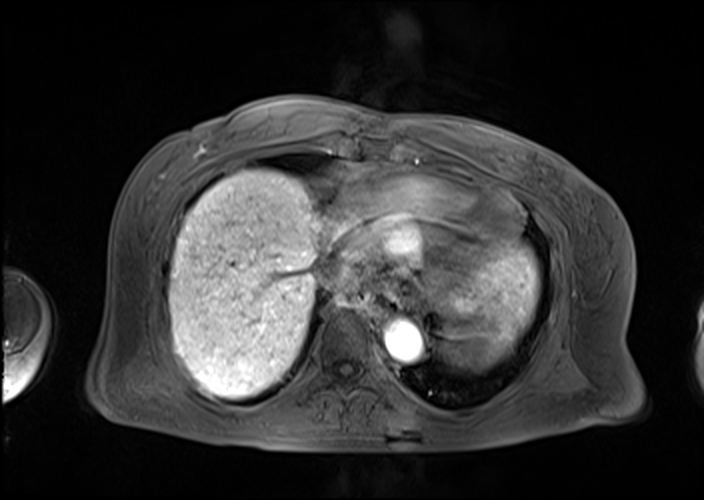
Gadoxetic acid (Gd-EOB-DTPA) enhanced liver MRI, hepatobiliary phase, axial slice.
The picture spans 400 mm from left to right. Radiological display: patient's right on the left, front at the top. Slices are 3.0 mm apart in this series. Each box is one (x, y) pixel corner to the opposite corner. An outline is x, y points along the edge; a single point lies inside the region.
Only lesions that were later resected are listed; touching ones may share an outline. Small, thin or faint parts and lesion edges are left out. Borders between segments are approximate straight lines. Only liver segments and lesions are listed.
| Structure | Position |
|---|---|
| segment II | (505, 284) |
| segment IV | (274, 205) |
| segment VII | (237, 344) |
| segment VIII | (216, 256) |